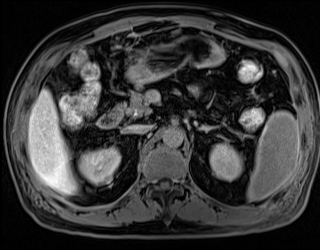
Gadoxetic acid (Gd-EOB-DTPA) enhanced liver MRI, hepatobiliary phase, axial image.
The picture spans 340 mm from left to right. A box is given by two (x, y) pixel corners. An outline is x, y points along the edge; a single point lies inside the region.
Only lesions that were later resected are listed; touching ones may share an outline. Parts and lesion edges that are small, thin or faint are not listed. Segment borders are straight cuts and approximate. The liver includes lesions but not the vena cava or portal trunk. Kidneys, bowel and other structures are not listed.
The liver is seen at (29, 88)-(79, 194). Spleen: (248, 114)-(296, 199). Right paraspinal muscle group (erector spinae): outline (135, 195) (137, 195) (145, 205) (147, 201) (155, 201) (159, 205) (160, 210) (152, 218) (145, 220) (101, 223) (86, 219) (84, 220) (80, 217) (91, 212) (111, 213) (114, 210) (125, 207). Left paraspinal muscle group (erector spinae): (196, 209).
No lesion that was later resected is cut by this slice.